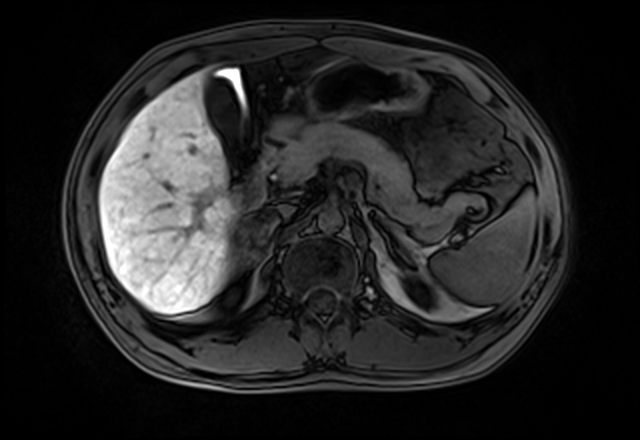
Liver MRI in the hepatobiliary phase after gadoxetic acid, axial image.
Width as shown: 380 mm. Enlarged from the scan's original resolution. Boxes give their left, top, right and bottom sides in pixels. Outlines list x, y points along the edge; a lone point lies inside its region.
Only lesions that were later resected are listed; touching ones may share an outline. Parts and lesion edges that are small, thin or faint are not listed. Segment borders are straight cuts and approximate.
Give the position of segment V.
Outline (192, 74) (201, 76) (205, 119) (221, 146) (225, 160) (225, 193) (204, 195) (165, 185) (102, 177) (130, 122) (162, 92).
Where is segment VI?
Outline (102, 178) (165, 186) (204, 196) (225, 196) (231, 208) (225, 232) (225, 277) (205, 303) (177, 313) (164, 313) (150, 309) (122, 285) (112, 271) (102, 233).
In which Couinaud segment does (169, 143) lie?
Segment V.
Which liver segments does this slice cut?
Segments V and VI.
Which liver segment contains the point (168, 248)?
Segment VI.